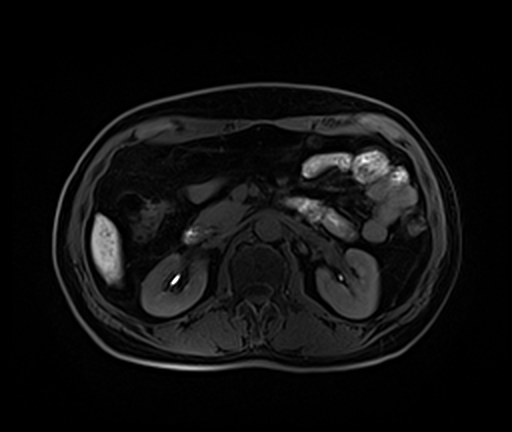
Preoperative liver MRI, hepatobiliary phase (gadoxetate), axial image.
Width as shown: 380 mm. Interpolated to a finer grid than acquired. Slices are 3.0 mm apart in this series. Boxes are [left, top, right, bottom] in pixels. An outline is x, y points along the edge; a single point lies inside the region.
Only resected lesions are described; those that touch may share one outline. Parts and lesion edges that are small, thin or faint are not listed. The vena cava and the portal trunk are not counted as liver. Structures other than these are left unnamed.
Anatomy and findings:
- Liver: outline 98,216 103,216 106,220 109,220 115,228 117,257 119,258 119,277 115,281 108,281 104,277 102,270 94,259 92,230
- Right paraspinal muscle group (erector spinae): outline 212,312 229,312 232,318 242,314 245,316 249,331 241,338 241,347 196,351 179,345 170,345 156,335 158,330 168,326 193,328 194,322 199,322
- Left paraspinal muscle group (erector spinae): outline 294,312 313,314 329,326 332,334 340,326 357,328 365,333 359,341 331,351 318,351 307,347 274,347 272,342 276,340 273,335 268,335 270,322 291,316